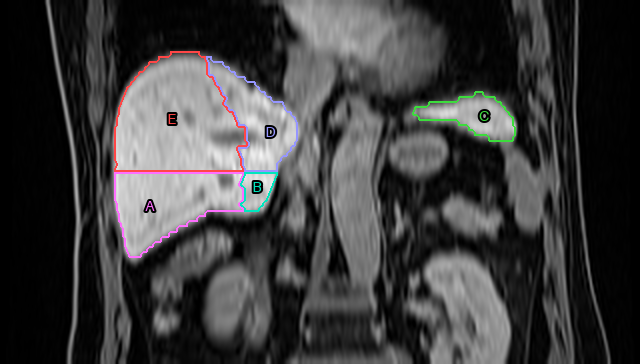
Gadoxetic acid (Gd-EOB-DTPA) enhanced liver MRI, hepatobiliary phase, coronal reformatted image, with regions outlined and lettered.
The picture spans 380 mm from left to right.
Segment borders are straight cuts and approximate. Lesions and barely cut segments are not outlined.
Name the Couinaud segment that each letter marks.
A: segment V
B: segment VI
C: segment II
D: segment VII
E: segment VIII